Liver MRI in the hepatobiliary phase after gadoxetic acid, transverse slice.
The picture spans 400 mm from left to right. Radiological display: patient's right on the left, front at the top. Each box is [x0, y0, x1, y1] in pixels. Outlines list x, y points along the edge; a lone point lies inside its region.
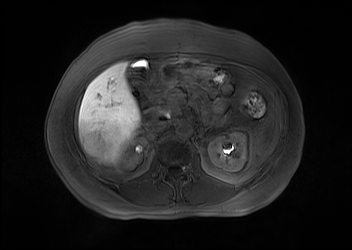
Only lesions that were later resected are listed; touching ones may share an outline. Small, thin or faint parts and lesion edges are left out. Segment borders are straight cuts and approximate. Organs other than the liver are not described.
Segment V is seen at (107, 94). Segment VI: (101, 136).